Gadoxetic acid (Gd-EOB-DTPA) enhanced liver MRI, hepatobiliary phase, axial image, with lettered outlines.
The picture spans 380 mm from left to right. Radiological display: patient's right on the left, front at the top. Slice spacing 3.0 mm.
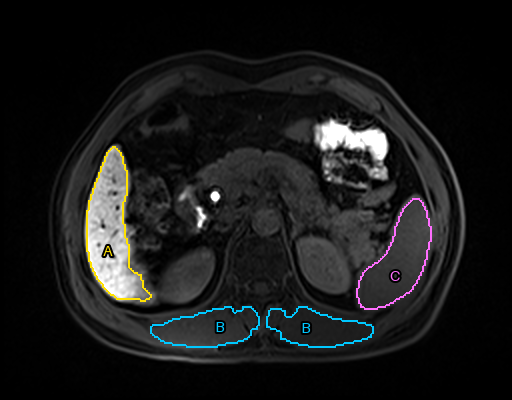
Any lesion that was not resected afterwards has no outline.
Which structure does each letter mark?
A: liver
B: paraspinal muscle group (erector spinae)
C: spleen